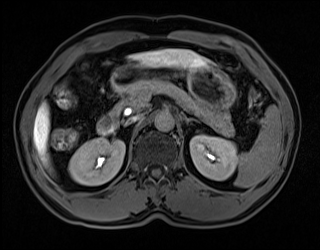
Preoperative liver MRI, hepatobiliary phase (gadoxetate), axial image.
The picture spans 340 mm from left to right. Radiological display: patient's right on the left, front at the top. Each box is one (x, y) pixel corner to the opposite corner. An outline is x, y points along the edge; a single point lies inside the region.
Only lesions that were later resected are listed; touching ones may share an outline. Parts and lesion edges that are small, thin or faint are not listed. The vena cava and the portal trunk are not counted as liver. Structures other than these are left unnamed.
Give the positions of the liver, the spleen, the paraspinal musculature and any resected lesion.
The liver is seen at (34, 104) to (48, 167) and (131, 49) to (205, 67). The spleen occupies outline 272,106 278,113 281,131 280,145 276,157 269,171 262,179 250,184 249,186 240,186 239,184 235,183 240,176 240,155 249,152 257,142 262,127 264,126 268,108. The right paraspinal musculature lies at (70, 183) to (155, 220). Left paraspinal musculature: (160, 181) to (244, 218).